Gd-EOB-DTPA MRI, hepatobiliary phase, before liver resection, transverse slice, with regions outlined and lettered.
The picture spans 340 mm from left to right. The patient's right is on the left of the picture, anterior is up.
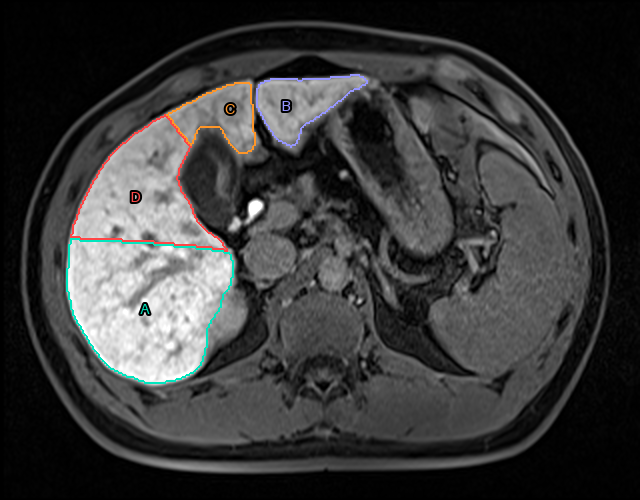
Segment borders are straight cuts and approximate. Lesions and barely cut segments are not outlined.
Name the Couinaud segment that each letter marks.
A: segment VI (right posterior section, inferior)
B: segment III (left lateral section, inferior)
C: segment IV (left medial section)
D: segment V (right anterior section, inferior)